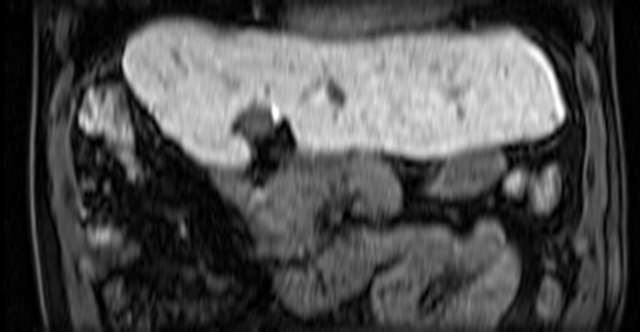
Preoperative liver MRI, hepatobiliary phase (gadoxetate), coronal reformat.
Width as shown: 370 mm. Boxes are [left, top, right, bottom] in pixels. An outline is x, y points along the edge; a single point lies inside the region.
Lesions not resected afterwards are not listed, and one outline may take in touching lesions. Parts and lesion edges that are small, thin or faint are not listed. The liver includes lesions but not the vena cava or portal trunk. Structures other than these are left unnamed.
Liver: [124, 16, 563, 170].
No lesion that was later resected is cut by this slice.